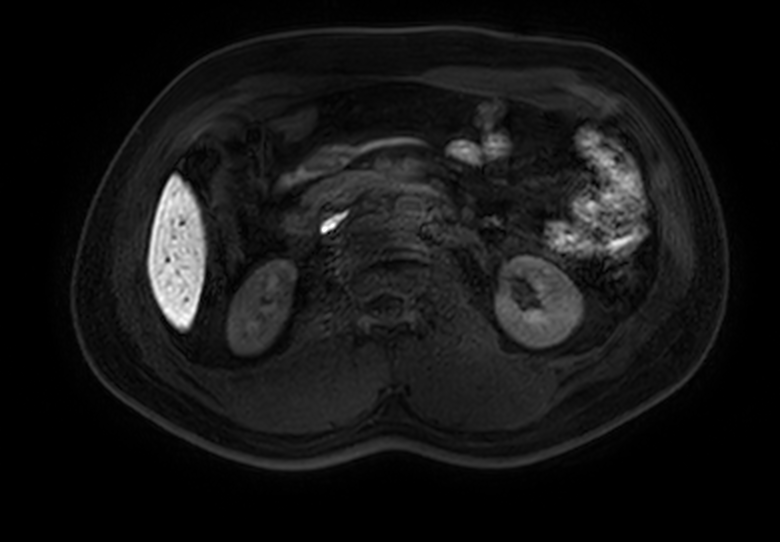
Preoperative liver MRI, hepatobiliary phase (gadoxetate), axial slice.
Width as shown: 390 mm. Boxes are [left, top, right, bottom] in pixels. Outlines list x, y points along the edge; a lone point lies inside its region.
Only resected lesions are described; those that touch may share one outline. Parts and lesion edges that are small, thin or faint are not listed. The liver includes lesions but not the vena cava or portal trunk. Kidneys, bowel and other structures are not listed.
{"liver": "[150, 174, 205, 333]", "right paraspinal musculature": "[228, 334, 389, 433]", "left paraspinal musculature": "[402, 324, 551, 431]"}
No resected lesion lies on this slice.